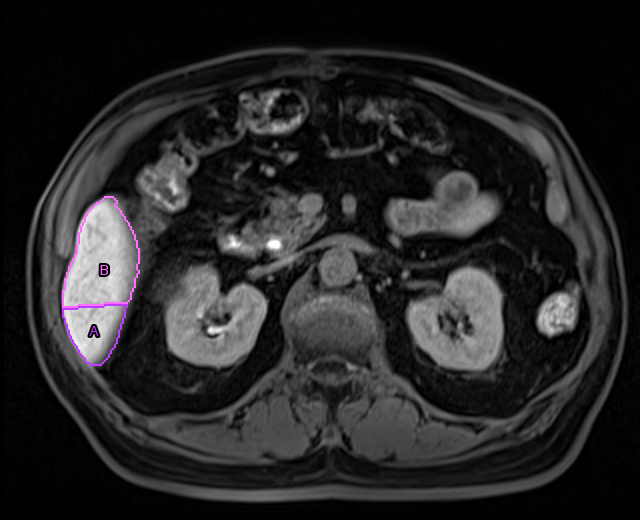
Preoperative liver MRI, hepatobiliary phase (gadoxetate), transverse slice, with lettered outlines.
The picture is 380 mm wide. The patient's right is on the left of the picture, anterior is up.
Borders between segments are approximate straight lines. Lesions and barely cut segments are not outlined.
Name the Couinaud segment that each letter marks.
A: segment VI
B: segment V